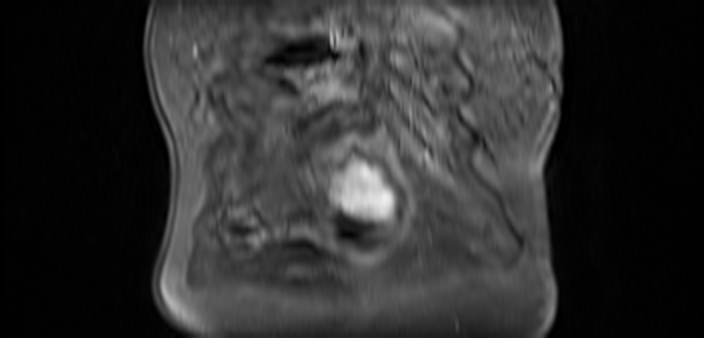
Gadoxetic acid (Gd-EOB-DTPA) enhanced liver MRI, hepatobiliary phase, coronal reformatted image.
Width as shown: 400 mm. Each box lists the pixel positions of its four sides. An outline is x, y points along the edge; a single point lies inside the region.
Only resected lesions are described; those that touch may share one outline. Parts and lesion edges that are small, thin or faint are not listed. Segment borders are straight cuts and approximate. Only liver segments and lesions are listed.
Segment III (left lateral section, inferior) lies at left=328, top=158, right=401, bottom=216.